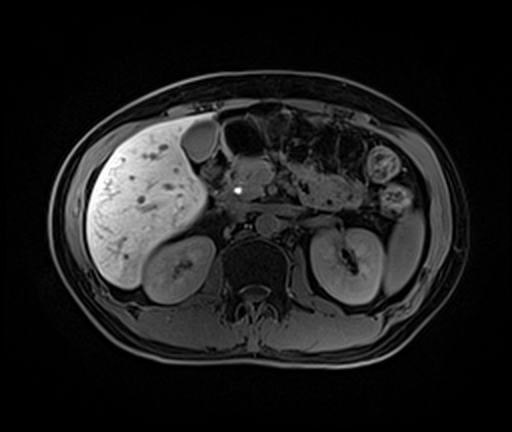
Gadoxetic acid (Gd-EOB-DTPA) enhanced liver MRI, hepatobiliary phase, axial slice.
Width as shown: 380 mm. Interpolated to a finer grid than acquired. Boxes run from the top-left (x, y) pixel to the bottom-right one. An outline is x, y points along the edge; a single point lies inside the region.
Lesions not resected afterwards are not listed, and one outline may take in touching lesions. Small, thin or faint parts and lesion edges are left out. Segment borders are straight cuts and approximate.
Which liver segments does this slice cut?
S5 and S6.
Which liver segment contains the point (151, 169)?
S5.
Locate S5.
Outline 180,118 183,118 189,127 183,132 179,145 193,175 205,190 205,199 199,211 90,199 102,168 118,146 154,124.